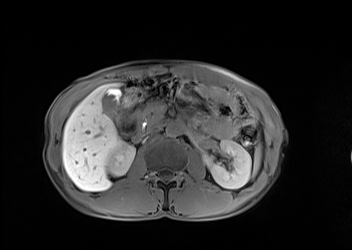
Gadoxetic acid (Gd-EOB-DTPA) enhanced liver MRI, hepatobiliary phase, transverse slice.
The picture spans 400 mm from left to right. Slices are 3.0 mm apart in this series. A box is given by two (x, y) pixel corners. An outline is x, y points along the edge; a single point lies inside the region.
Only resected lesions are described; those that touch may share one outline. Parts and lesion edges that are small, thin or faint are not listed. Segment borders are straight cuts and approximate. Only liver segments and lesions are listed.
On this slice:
- Segment IV (left medial section): outline (113, 83) (122, 83) (122, 84) (121, 85) (115, 85) (114, 86) (109, 86) (108, 87) (106, 87) (104, 89) (103, 92) (100, 89) (100, 86) (101, 86) (102, 85) (107, 85) (108, 84) (112, 84)
- Segment V (right anterior section, inferior): (63, 88)-(117, 147)
- Segment VI (right posterior section, inferior): (63, 145)-(116, 190)
No lesion that was later resected is cut by this slice.